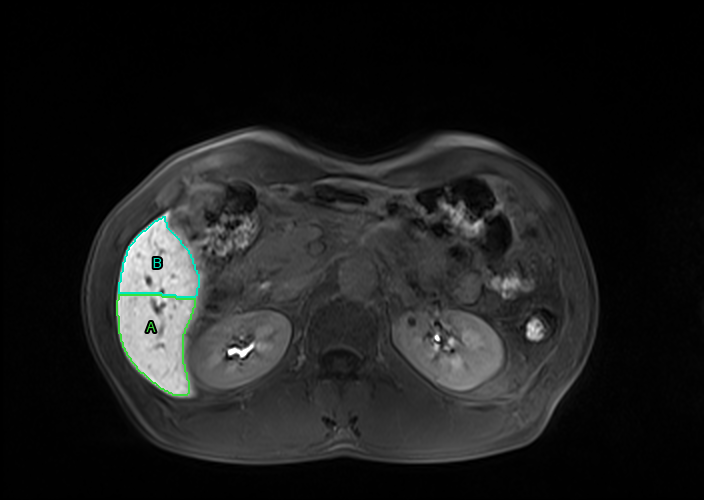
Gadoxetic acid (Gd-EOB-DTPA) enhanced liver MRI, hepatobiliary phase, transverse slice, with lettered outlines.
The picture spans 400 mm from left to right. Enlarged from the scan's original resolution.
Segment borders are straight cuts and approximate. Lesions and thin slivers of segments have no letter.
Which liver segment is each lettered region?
A: segment VI (right posterior section, inferior)
B: segment V (right anterior section, inferior)